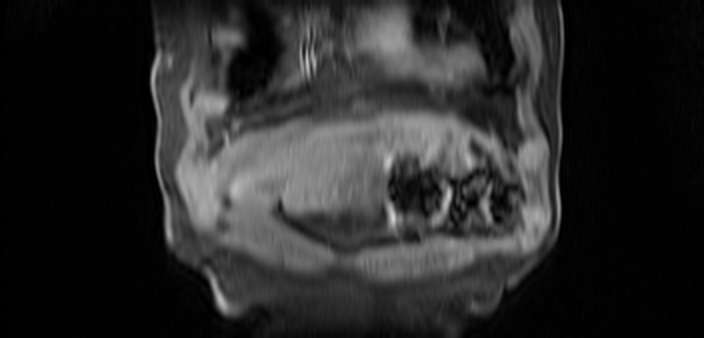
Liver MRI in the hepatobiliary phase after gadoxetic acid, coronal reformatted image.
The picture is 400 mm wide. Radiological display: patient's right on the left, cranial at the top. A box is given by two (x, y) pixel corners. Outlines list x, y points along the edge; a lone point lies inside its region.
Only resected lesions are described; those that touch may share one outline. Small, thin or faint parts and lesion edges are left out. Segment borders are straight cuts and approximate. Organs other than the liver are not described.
{"segment II": "(318, 111)-(453, 137)", "segment III": "(282, 137)-(439, 210)", "segment IV": "outline (311, 132) (317, 132) (317, 136) (313, 136) (293, 159) (287, 178) (278, 189) (271, 191) (262, 205) (243, 205) (236, 199) (232, 186) (238, 175) (250, 169) (261, 153) (266, 153) (274, 143) (280, 143) (283, 137) (308, 137)"}